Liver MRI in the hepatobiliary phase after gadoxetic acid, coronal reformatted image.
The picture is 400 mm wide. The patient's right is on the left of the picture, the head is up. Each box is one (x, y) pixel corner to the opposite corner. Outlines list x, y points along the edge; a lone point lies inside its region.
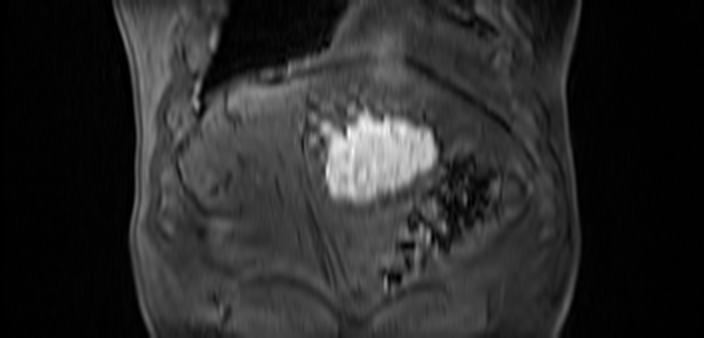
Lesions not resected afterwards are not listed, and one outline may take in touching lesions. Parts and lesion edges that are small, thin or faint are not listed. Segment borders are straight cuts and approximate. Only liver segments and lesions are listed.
Segment 2 lies at outline 349,106 354,106 357,111 372,111 375,116 392,116 394,121 426,121 427,125 426,126 305,126 304,125 304,117 305,116 344,116 346,114. Segment 3: outline 427,126 441,157 432,168 421,168 410,184 379,189 376,200 355,205 348,194 330,194 320,183 324,170 318,162 318,149 310,141 316,127.
No lesion that was later resected is cut by this slice.